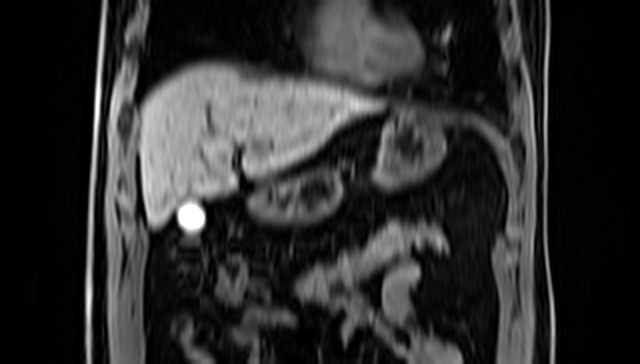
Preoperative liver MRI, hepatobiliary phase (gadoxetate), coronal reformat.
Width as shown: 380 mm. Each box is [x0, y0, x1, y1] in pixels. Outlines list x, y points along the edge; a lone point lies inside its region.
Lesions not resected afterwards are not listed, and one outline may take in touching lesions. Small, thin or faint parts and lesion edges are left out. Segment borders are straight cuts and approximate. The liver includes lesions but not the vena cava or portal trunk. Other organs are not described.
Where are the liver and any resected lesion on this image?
The liver is seen at [142, 61, 381, 221].